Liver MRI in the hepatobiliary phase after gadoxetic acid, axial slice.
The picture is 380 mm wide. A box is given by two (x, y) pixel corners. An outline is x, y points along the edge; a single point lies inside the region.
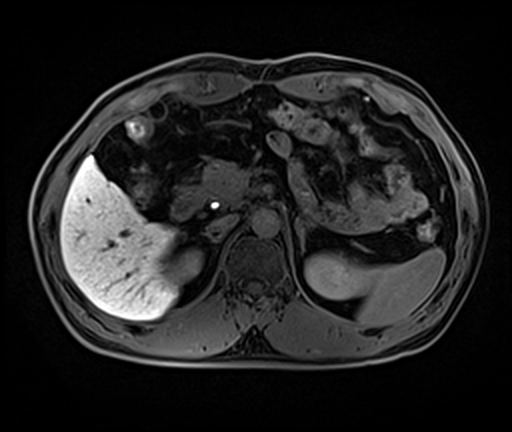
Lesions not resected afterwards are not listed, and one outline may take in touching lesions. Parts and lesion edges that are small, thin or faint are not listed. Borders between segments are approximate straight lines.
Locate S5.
Outline (88, 156) (93, 158) (103, 177) (127, 196) (133, 209) (146, 222) (159, 224) (171, 230) (173, 235) (169, 238) (169, 245) (82, 261) (73, 265) (64, 263) (60, 243) (62, 210) (68, 190) (82, 162).
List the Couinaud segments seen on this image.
S5 and S6.
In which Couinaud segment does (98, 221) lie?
S5.